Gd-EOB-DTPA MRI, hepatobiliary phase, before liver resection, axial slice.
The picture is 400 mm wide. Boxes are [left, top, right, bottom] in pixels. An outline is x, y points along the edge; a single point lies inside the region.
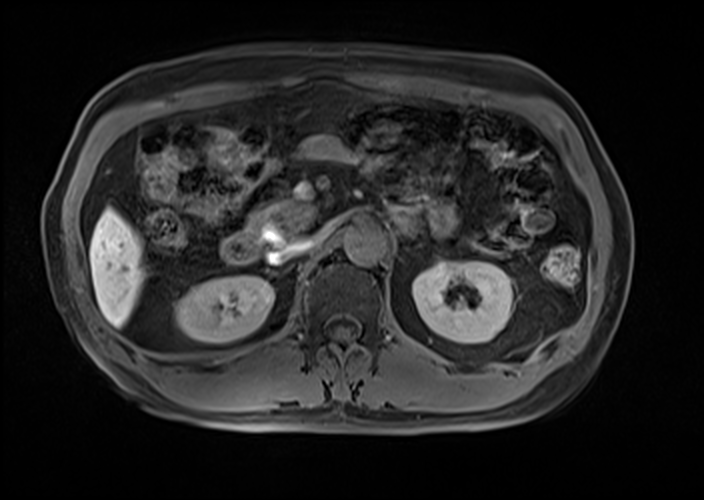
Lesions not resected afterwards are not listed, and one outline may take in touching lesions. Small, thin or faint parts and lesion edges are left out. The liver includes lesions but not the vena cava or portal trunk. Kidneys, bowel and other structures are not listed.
The liver occupies [90, 206, 143, 327]. The right paraspinal muscle group lies at [166, 350, 339, 409]. The left paraspinal muscle group lies at [350, 348, 517, 407].
No resected lesion lies on this slice.